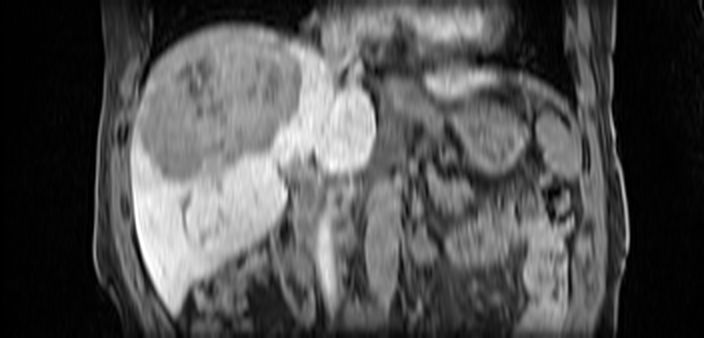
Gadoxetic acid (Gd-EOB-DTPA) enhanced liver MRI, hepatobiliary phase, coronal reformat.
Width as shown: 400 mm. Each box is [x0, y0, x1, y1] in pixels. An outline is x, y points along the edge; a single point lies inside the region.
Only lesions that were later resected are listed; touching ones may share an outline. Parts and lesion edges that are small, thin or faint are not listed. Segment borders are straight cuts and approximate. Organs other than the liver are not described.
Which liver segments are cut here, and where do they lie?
Segment I is seen at outline 352,80 355,85 361,85 371,101 375,112 375,135 363,172 355,173 352,179 337,179 334,173 323,173 316,167 314,143 334,95. Segment II lies at outline 427,69 494,69 497,77 493,83 481,83 478,89 469,89 466,94 435,94 426,83. Segment V occupies outline 132,153 306,153 307,157 304,163 279,165 277,172 291,186 281,207 283,215 276,216 256,242 231,252 208,274 193,279 179,310 171,311 156,289 140,246 132,194. Segment VIII lies at outline 211,21 260,21 262,26 274,26 277,32 296,32 315,48 315,56 325,64 333,98 310,152 132,152 152,64 164,56 164,48 172,48 181,37 194,32 197,26 209,26. The lesion is seen at outline 197,32 276,37 275,46 289,48 299,64 299,98 266,152 245,152 230,168 204,164 192,179 173,184 162,178 146,151 140,117 156,59 164,56 164,48, located in segment VIII with extension into segment V, 103 mm across on this slice.